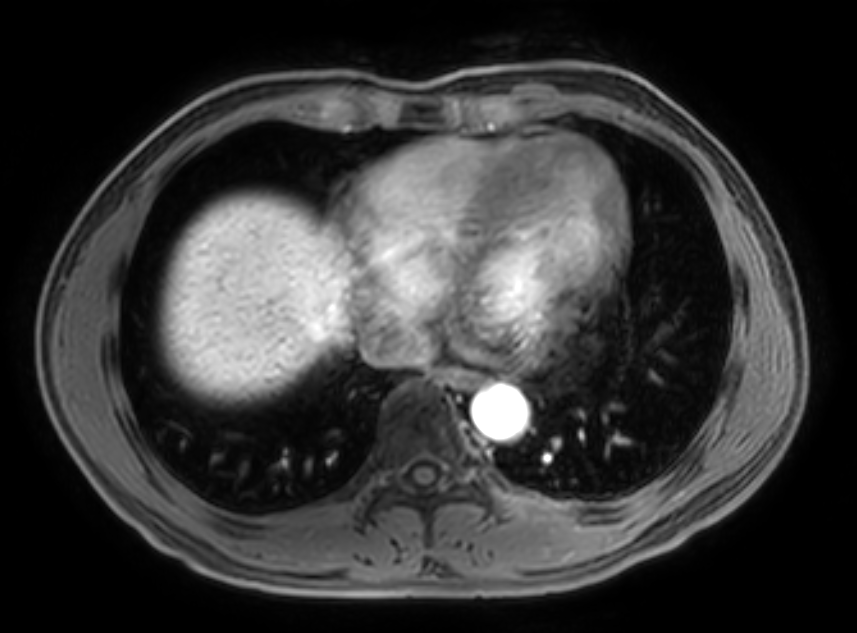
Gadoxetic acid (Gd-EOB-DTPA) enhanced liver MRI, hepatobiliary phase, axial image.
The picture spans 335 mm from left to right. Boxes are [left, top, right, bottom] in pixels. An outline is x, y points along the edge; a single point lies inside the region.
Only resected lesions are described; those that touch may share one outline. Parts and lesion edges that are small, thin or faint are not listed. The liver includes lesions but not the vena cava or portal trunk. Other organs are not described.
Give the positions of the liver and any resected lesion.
Liver: outline 240,197 289,206 328,241 336,264 333,310 340,317 340,329 328,350 287,389 249,401 205,401 181,385 168,366 162,339 163,297 170,266 186,234 211,209.